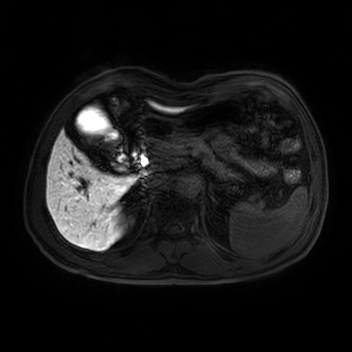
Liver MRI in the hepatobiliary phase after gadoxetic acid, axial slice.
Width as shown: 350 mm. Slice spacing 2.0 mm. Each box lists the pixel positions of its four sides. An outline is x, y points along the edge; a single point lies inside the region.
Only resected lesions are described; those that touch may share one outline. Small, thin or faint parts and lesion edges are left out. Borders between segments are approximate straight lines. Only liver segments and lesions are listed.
Segment III: outline (151, 102) (153, 102) (158, 105) (160, 105) (164, 107) (184, 108) (182, 110) (178, 111) (177, 112) (170, 112) (169, 111) (158, 109) (154, 107) (151, 104). Segment V lies at outline (62, 130) (69, 141) (114, 172) (123, 175) (145, 174) (132, 183) (47, 200) (48, 168) (54, 146). Segment VI lies at outline (129, 184) (131, 184) (127, 190) (116, 200) (119, 207) (118, 223) (121, 228) (121, 233) (106, 248) (94, 250) (80, 246) (68, 240) (59, 231) (49, 210) (47, 201).